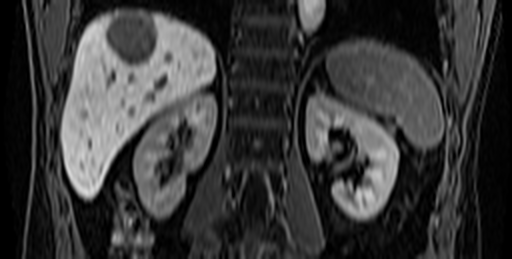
Liver MRI in the hepatobiliary phase after gadoxetic acid, coronal reformat.
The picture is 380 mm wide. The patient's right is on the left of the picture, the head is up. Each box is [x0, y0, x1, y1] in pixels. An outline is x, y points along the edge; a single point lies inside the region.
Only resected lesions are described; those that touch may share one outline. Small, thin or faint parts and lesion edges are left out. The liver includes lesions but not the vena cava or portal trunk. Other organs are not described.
The liver lies at outline 117,8 148,8 188,24 209,41 215,53 215,71 208,84 153,112 113,154 97,193 93,197 82,197 64,164 62,118 74,79 80,41 93,20. The spleen occupies outline 334,45 393,45 411,53 411,59 437,90 443,114 437,134 441,140 432,149 421,149 410,140 400,116 362,108 341,96 326,67. The focal liver lesion is seen at outline 119,8 148,8 151,15 157,17 157,39 153,55 149,63 142,64 140,68 123,68 118,53 113,52 106,43 104,29 108,27 112,13, measuring 48 mm on this slice, hypointense to the surrounding liver.